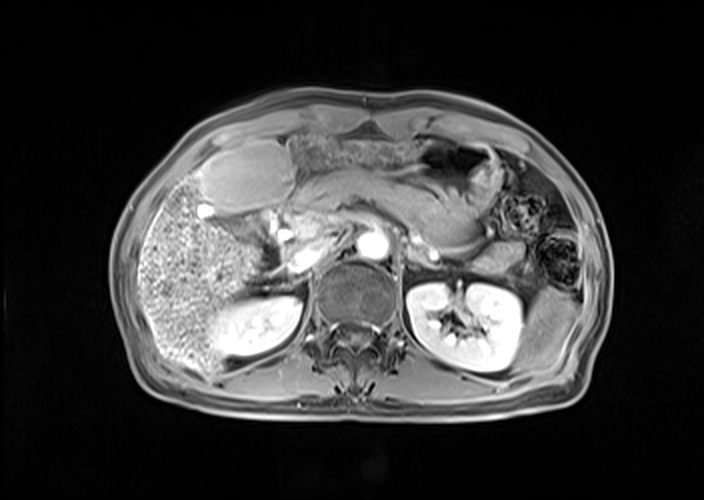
Gadoxetic acid (Gd-EOB-DTPA) enhanced liver MRI, hepatobiliary phase, transverse slice.
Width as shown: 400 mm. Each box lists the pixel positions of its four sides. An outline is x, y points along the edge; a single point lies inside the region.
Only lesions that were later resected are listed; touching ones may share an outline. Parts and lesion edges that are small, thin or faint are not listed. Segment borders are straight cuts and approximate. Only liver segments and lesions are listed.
{"Couinaud segment III": "outline (290, 132) (331, 134) (336, 140) (393, 138) (433, 141) (423, 153) (415, 157) (356, 165) (315, 175) (300, 175) (296, 173) (294, 156) (286, 141)", "Couinaud segment IV": "outline (252, 138) (275, 138) (287, 144) (293, 156) (295, 183) (281, 201) (261, 209) (230, 211) (212, 207) (209, 201) (196, 205) (185, 189) (174, 187) (204, 160)", "Couinaud segment V": "outline (172, 188) (181, 188) (191, 196) (198, 216) (235, 234) (243, 242) (247, 273) (241, 287) (198, 289) (138, 285) (142, 246)", "Couinaud segment VI": "outline (138, 286) (237, 290) (229, 301) (224, 301) (211, 314) (205, 326) (205, 343) (213, 358) (211, 369) (180, 365) (158, 351) (140, 305)", "liver lesion": "outline (252, 138) (275, 138) (283, 146) (291, 162) (291, 183) (285, 195) (279, 201) (270, 201) (253, 209) (212, 207) (209, 201) (202, 199) (198, 189) (200, 164) (214, 154); located in Couinaud segment IV; 55 mm across on this slice"}